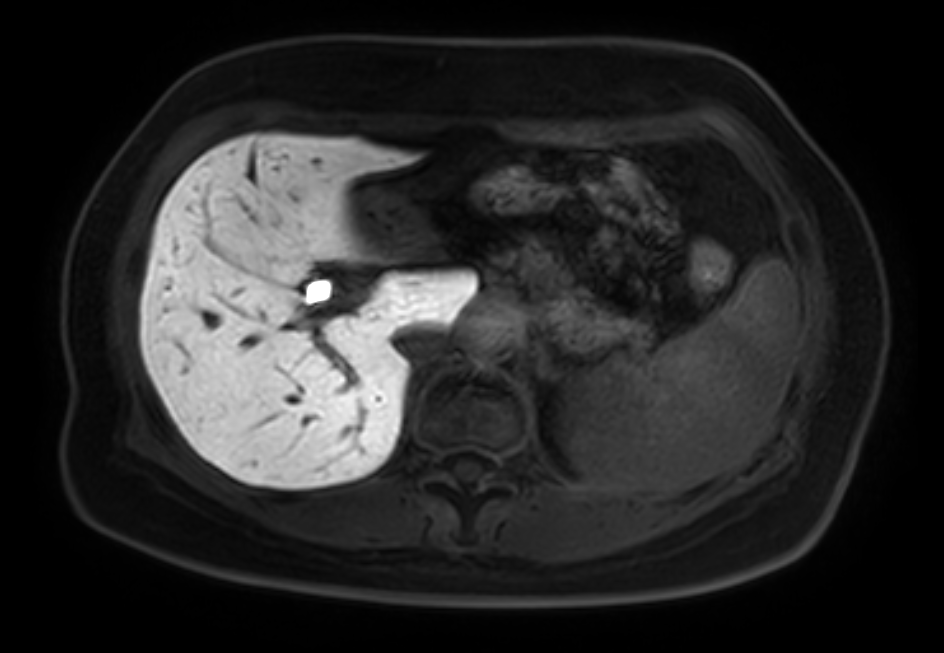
Preoperative liver MRI, hepatobiliary phase (gadoxetate), axial slice.
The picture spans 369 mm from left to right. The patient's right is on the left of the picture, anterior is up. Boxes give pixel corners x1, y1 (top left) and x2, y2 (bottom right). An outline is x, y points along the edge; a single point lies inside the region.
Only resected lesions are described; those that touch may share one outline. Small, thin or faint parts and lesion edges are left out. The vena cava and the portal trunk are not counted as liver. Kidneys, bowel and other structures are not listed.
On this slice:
- Liver: x1=142 y1=134 x2=478 y2=486
- Spleen: x1=566 y1=259 x2=794 y2=487
- Right paraspinal musculature: x1=266 y1=479 x2=459 y2=542
- Left paraspinal musculature: x1=475 y1=487 x2=657 y2=555
No resected lesion lies on this slice.